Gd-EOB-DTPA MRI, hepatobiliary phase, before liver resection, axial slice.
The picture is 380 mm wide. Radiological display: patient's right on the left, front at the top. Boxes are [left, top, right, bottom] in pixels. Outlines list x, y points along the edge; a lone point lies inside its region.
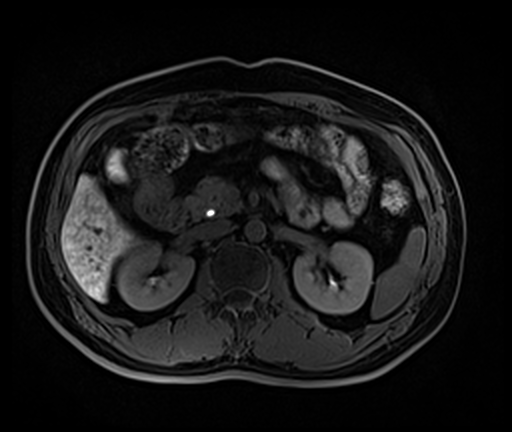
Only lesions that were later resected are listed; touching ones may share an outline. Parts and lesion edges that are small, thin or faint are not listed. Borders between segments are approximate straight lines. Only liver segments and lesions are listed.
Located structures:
- Segment V: (89, 223)
- Segment VI: (91, 267)